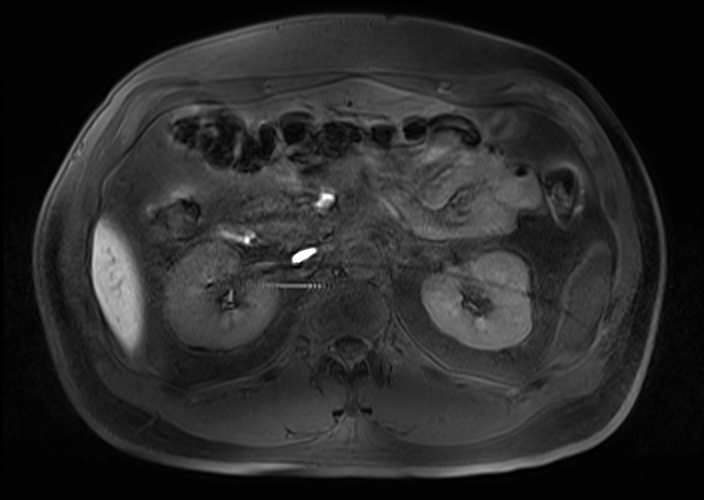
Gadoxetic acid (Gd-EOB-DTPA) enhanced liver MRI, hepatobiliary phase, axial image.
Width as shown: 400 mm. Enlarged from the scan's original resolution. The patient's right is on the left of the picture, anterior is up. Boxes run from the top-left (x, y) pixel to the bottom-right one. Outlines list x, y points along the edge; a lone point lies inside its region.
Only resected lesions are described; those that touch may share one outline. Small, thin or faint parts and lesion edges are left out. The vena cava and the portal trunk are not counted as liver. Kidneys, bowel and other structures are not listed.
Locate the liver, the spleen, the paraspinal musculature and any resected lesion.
The liver is seen at outline 102,218 109,218 123,238 139,290 139,335 133,347 128,347 118,332 108,325 92,285 92,246 96,226. The spleen lies at outline 594,266 599,268 601,282 599,307 595,308 591,323 588,323 583,331 576,333 575,337 570,337 570,334 564,331 564,324 568,323 568,306 576,280 580,274. The right paraspinal musculature occupies outline 296,360 307,362 309,379 314,384 331,380 341,384 345,392 343,405 333,412 333,423 327,429 311,435 212,435 192,425 190,414 196,408 216,398 231,398 236,392 257,392. The left paraspinal musculature is seen at outline 400,358 421,366 434,378 452,386 493,390 509,402 503,425 481,437 420,437 396,433 391,427 374,421 372,408 360,401 360,386 368,380 380,386 391,384 394,362.
No resected lesion lies on this slice.